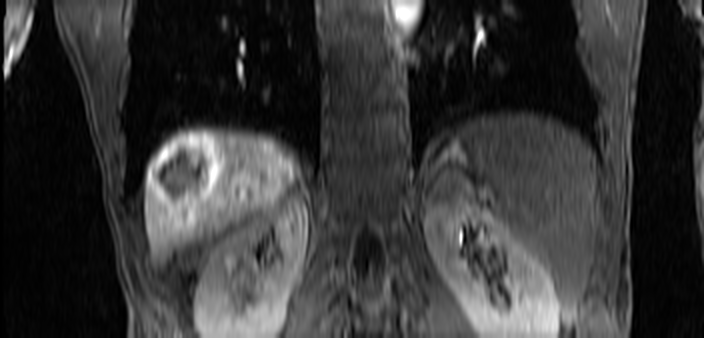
Hepatobiliary-phase MRI of the liver with Gd-EOB-DTPA, coronal reformat.
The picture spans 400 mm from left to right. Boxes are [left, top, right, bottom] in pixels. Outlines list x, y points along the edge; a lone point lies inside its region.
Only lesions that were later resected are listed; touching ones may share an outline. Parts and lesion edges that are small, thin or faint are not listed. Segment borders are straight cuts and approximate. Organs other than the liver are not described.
{"segment VI (right posterior section, inferior)": "outline 145,184 303,185 303,188 274,210 257,210 254,216 233,221 222,231 209,231 206,237 181,242 166,258 153,258 152,244 146,236", "segment VII (right posterior section, superior)": "outline 177,127 224,127 227,132 264,132 283,148 293,149 307,183 147,184 150,154 160,143 168,143 176,135", "liver lesion": "outline 177,127 200,127 203,132 210,132 223,149 221,178 202,205 157,205 154,200 146,199 150,154 160,143 168,143 176,135; in segment VII, extending into segment VI; 53 mm across on this slice"}